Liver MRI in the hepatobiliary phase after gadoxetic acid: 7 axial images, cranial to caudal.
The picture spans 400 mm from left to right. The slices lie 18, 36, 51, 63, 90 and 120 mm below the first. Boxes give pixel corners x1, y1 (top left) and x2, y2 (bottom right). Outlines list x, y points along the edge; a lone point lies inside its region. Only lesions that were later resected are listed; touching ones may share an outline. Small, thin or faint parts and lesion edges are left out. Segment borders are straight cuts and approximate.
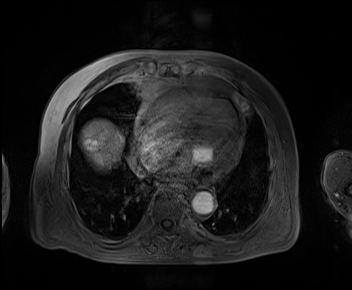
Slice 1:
Cuts S8. Liver lesion at x1=82 y1=119 x2=122 y2=167, lying in S8, longest diameter 57 mm here.
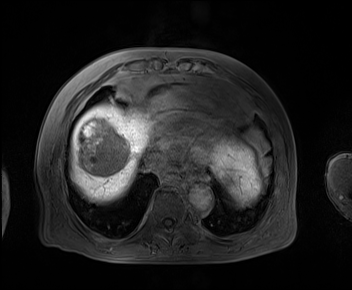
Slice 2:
Cuts S2, S4, S7 and S8. Liver lesion at x1=77 y1=116 x2=130 y2=178, located in S8, longest diameter 73 mm here, darker than the surrounding parenchyma.
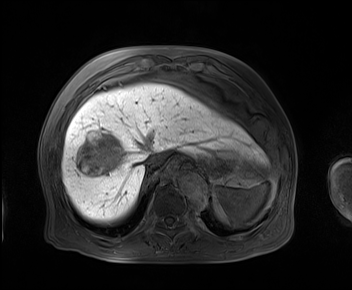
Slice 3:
Cuts S2, S4, S7 and S8. Liver lesion at x1=77 y1=131 x2=123 y2=175, lying in S8, measuring 57 mm on this slice, hypointense relative to the liver.
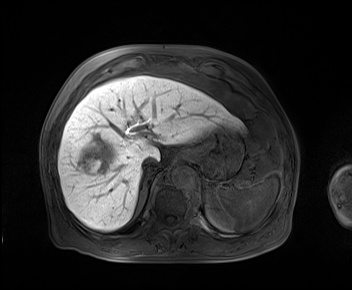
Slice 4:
Cuts S1, S2, S4, S7 and S8. Liver lesion at x1=80 y1=133 x2=114 y2=173, lying in S8, measuring 47 mm on this slice, hypointense to the surrounding liver.
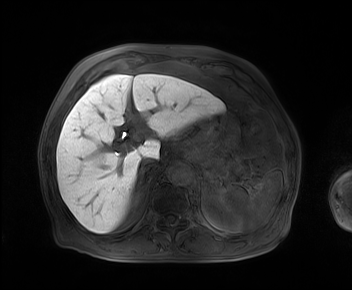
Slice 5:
Cuts S1, S3, S4, S7 and S8.
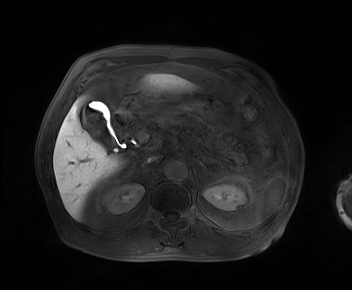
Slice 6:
Cuts S3, S5 and S6.
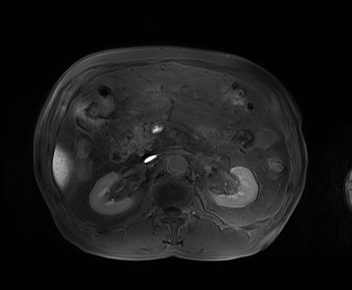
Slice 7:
Cuts the liver.
Impression: liver lesion in S8, up to 73 mm across; later resected. Histology of the resected specimen: hepatocellular carcinoma.